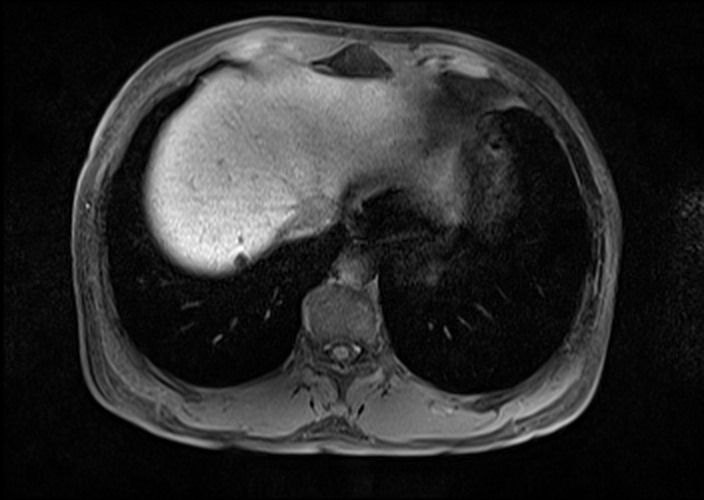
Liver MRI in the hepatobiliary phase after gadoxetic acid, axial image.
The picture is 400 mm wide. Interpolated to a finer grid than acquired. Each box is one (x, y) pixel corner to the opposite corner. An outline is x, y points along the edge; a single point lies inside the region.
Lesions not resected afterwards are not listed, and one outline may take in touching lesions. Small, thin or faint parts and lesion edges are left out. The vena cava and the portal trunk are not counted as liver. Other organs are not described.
The liver is seen at outline 282,70 309,70 330,78 379,80 397,86 411,110 413,157 425,162 451,154 451,213 447,203 428,195 401,167 360,171 343,182 337,195 320,193 300,201 277,226 273,239 239,265 210,271 174,257 160,239 148,207 152,156 164,128 220,72 261,76.